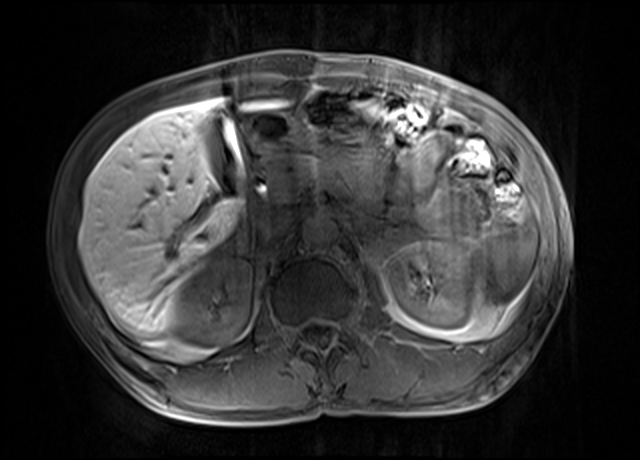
Gadoxetic acid (Gd-EOB-DTPA) enhanced liver MRI, hepatobiliary phase, axial slice.
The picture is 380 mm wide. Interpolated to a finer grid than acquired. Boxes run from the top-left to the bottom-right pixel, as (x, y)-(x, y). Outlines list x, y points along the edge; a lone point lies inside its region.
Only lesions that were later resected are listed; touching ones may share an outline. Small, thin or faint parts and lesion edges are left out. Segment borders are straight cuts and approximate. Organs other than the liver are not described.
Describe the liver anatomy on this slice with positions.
Segment IV (left medial section) is seen at (187, 119). Segment V (right anterior section, inferior) lies at (128, 185). Segment VI (right posterior section, inferior) is seen at (136, 269).
This slice passes through no resected lesion.